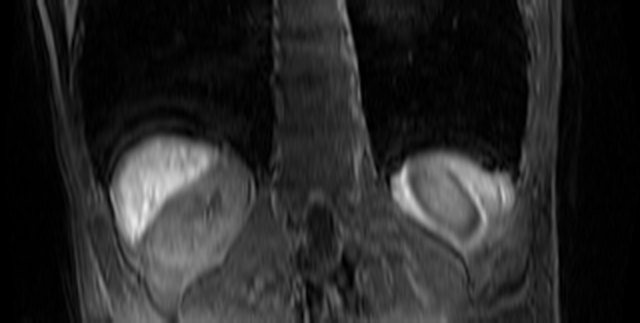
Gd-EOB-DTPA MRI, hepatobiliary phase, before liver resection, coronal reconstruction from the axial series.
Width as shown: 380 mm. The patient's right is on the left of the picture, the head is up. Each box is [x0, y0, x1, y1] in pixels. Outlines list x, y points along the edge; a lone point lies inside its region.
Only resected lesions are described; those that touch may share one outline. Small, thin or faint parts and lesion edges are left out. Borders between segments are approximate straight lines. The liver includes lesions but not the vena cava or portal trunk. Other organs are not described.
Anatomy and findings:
- Liver: [120, 136, 207, 236]
No lesion that was later resected is cut by this slice.